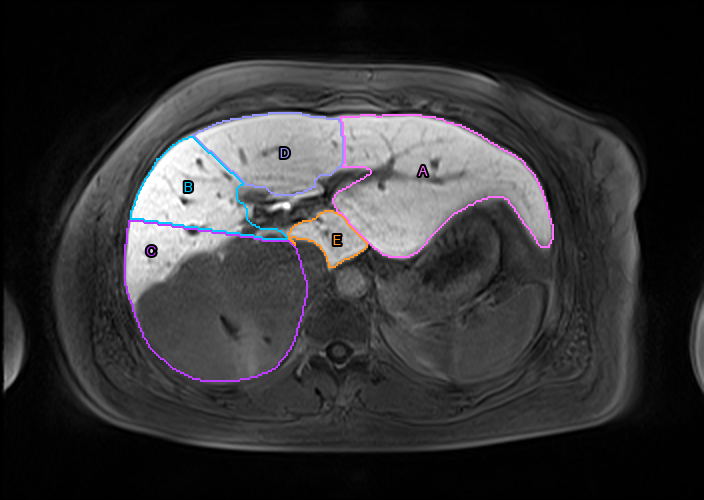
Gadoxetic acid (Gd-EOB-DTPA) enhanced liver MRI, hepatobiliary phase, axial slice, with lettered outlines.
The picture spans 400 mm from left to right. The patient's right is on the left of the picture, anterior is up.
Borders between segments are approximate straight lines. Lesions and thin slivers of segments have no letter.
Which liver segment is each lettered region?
A: segment III
B: segment V
C: segment VI
D: segment IV
E: segment I